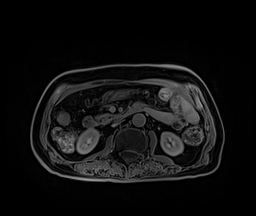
Preoperative liver MRI, hepatobiliary phase (gadoxetate), axial image.
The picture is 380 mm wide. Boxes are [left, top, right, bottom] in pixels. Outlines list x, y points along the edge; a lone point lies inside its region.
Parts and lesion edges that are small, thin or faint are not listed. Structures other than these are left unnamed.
{"right paraspinal muscle group": "outline 95,160 115,160 124,165 124,173 122,176 118,174 100,176 98,174 84,174 74,170 75,164 91,163", "left paraspinal muscle group": "outline 147,159 151,159 152,160 160,162 163,165 172,165 173,166 178,166 180,168 180,170 174,174 164,174 163,175 133,175 133,169 136,168 140,164 141,164 143,162 144,162"}